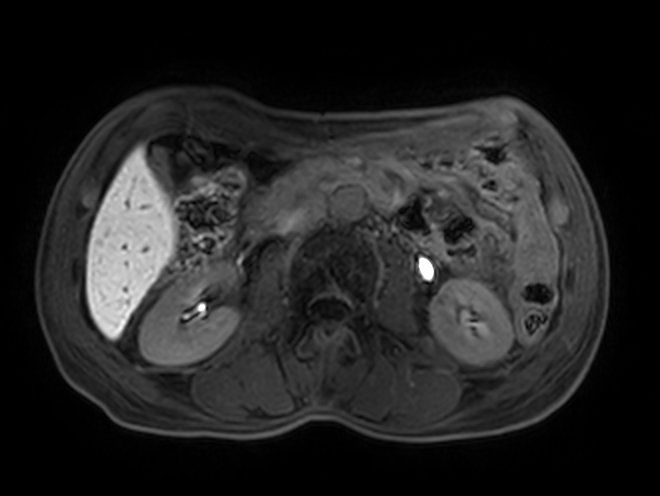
Preoperative liver MRI, hepatobiliary phase (gadoxetate), axial image.
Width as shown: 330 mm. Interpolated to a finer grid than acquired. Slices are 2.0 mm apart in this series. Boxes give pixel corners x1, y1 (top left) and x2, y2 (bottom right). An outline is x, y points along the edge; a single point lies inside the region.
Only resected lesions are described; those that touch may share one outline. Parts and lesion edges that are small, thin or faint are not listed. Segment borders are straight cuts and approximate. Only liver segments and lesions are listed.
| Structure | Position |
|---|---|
| Couinaud segment V | (134, 225) |
| Couinaud segment VI | (114, 291) |